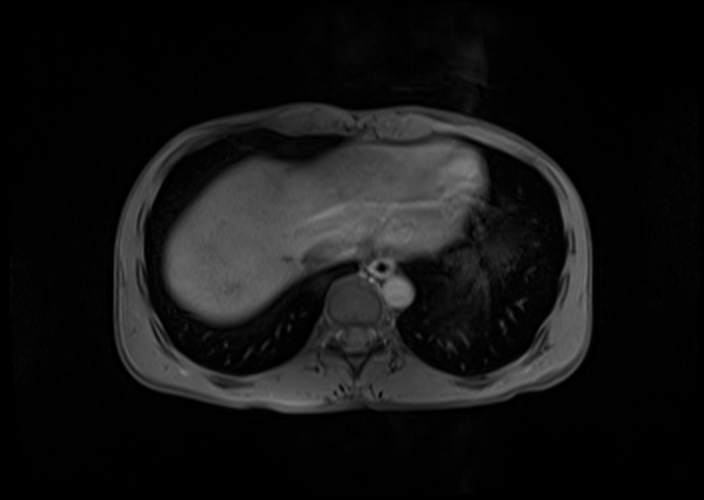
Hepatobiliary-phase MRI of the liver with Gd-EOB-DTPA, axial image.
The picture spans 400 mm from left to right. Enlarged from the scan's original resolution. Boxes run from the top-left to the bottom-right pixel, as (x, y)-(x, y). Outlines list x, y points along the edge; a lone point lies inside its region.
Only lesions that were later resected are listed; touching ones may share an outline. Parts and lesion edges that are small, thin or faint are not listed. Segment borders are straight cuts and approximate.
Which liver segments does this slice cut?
Segments IV, VII and VIII.
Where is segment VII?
Outline (214, 200) (299, 248) (273, 289) (241, 309) (214, 311) (192, 303) (172, 269) (174, 246) (182, 228) (204, 204).
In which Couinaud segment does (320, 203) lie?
Segment IV.
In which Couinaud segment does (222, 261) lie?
Segment VII.
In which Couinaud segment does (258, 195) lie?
Segment VIII.